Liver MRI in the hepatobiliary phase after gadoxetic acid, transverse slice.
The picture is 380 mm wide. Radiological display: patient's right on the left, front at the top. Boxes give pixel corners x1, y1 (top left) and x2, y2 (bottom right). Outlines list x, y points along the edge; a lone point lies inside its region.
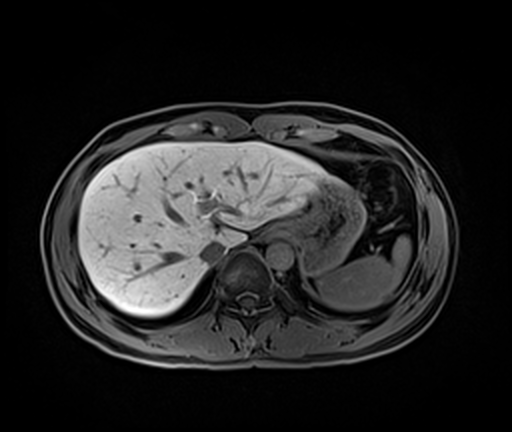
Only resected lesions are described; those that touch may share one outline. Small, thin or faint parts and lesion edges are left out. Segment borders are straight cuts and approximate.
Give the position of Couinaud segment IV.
Outline 162,142 211,142 211,161 215,176 215,219 213,227 207,230 205,237 184,223 163,199 131,171 114,161 136,148.
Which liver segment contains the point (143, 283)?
Couinaud segment VII.
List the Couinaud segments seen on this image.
Couinaud segments I, II, IV, VII and VIII.
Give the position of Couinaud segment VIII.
Outline 110,162 117,162 131,172 163,200 184,224 207,238 209,243 199,255 174,255 157,251 80,253 78,220 82,198 90,182.